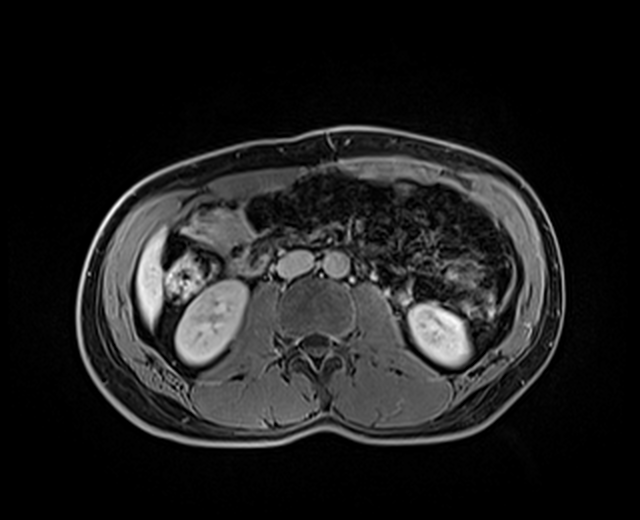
Gd-EOB-DTPA MRI, hepatobiliary phase, before liver resection, axial slice.
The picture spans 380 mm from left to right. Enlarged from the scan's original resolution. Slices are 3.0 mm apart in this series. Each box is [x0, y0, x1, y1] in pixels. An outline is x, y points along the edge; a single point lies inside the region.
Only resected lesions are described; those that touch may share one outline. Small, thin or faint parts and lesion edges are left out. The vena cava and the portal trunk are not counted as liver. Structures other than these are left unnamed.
The liver is seen at [136, 228, 165, 325]. The right back muscle group (paraspinal) lies at [192, 366, 317, 427]. Left back muscle group (paraspinal): [330, 360, 451, 423].
No lesion that was later resected is cut by this slice.